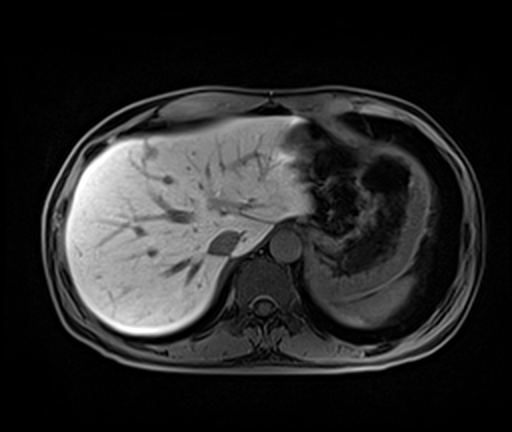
Gadoxetic acid (Gd-EOB-DTPA) enhanced liver MRI, hepatobiliary phase, axial image.
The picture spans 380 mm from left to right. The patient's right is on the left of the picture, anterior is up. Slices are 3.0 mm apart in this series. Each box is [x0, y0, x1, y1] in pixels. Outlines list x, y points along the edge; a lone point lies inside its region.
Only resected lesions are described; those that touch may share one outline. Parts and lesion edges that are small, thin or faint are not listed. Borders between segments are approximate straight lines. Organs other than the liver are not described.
S1 occupies outline 228,212 243,214 267,222 271,224 271,229 249,251 241,255 234,255 234,248 240,236 235,231 220,231 220,218. S2 lies at outline 256,116 295,116 299,120 291,128 287,141 299,152 299,157 293,165 309,198 307,213 288,215 279,221 268,223 230,211 202,156 188,135 188,132 213,126 224,120. S4 occupies outline 164,134 189,136 229,210 219,218 219,225 86,171 102,152 118,142. S7 is seen at outline 200,250 207,250 210,254 221,256 225,260 215,280 211,299 195,319 165,333 128,333 116,329 86,305 74,283 87,282. S8 lies at outline 84,172 95,174 190,216 209,220 219,226 219,233 211,240 207,249 124,269 87,281 74,281 66,255 66,224 76,188. The lesion is seen at outline 148,146 157,146 157,157 146,157 144,155 144,150, lying in S4, longest diameter 12 mm here, darker than the surrounding parenchyma.